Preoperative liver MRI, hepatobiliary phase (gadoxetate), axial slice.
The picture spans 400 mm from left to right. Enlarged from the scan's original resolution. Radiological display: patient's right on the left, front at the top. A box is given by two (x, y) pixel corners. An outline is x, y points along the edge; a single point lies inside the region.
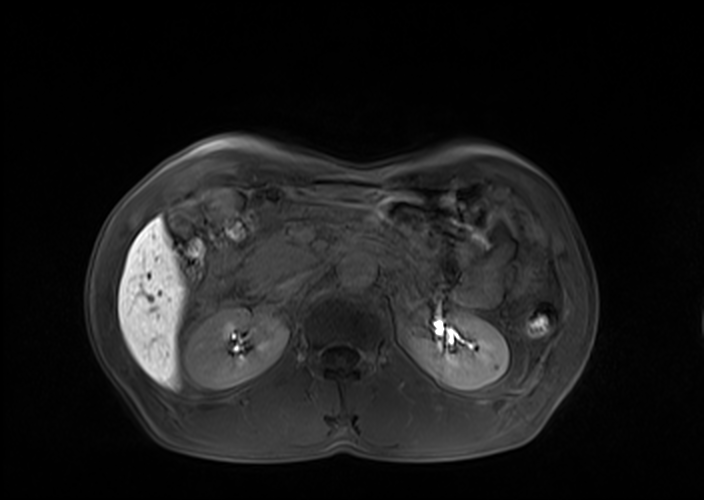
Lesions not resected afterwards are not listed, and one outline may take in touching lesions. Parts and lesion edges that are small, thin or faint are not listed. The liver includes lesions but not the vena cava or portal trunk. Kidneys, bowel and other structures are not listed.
Liver: (118, 218)-(183, 385). The right paraspinal musculature lies at (294, 414). Left paraspinal musculature: (348, 364)-(499, 449).
No lesion that was later resected is cut by this slice.